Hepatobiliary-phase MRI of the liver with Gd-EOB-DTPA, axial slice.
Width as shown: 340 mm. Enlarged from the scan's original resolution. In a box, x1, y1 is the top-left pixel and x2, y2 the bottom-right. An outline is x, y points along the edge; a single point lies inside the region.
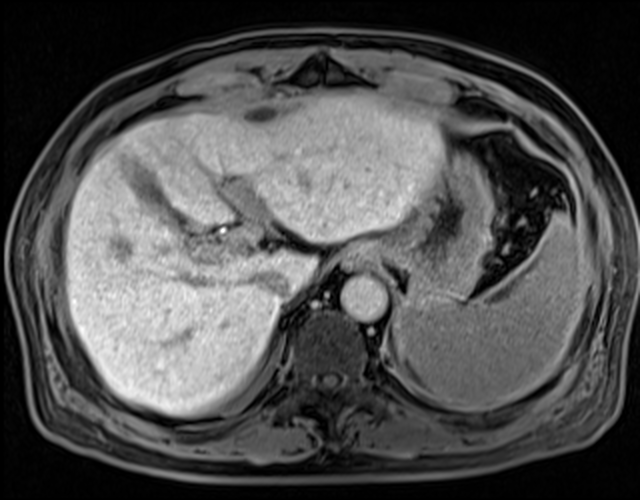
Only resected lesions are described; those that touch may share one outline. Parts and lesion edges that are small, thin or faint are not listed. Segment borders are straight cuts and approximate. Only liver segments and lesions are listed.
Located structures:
- Segment I (caudate lobe): outline 280,248 317,256 315,273 299,291 290,291 288,289 290,284 279,273 252,271 248,265 248,258 252,254 262,250 271,252
- Segment III (left lateral section, inferior): outline 360,92 387,96 431,118 443,134 445,165 429,193 393,227 337,243 312,243 284,225 248,179 244,156 228,116 258,100 273,102 278,98 310,94
- Segment IV (left medial section): outline 188,114 223,114 233,126 245,175 263,198 269,214 269,227 249,257 240,255 100,161 120,136 138,124
- Segment VII (right posterior section, superior): outline 240,280 249,280 277,298 269,335 255,363 239,383 219,399 191,413 168,413 120,395 94,363 72,315 70,284
- Segment VIII (right anterior section, superior): outline 96,162 119,172 247,258 253,275 239,281 70,283 64,273 66,218 78,184
- Focal liver lesion 1: outline 116,234 127,236 133,242 133,247 135,248 133,255 121,263 114,261 114,258 108,253 110,238; in segment VIII; 16 mm across on this slice; hypointense to the surrounding liver
- Focal liver lesion 2: outline 290,98 301,98 303,100 303,107 299,111 292,111 291,113 280,117 273,123 250,125 249,123 238,119 240,112 246,106 249,106 258,100 263,100 264,102 287,102; lying in segment III; measuring 36 mm on this slice; darker than the surrounding parenchyma